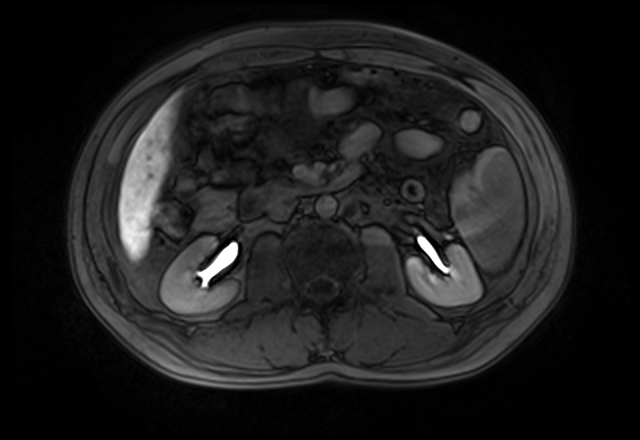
Gadoxetic acid (Gd-EOB-DTPA) enhanced liver MRI, hepatobiliary phase, transverse slice.
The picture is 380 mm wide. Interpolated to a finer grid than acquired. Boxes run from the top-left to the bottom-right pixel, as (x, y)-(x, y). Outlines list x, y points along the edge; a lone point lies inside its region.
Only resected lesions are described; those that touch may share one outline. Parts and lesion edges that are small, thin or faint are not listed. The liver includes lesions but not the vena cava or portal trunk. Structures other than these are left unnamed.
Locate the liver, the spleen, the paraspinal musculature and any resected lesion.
The liver occupies (120, 104)-(171, 257). The spleen lies at (452, 148)-(521, 271). The right paraspinal musculature is seen at (192, 312)-(323, 367). Left paraspinal musculature: (328, 308)-(457, 365).
This slice passes through no resected lesion.